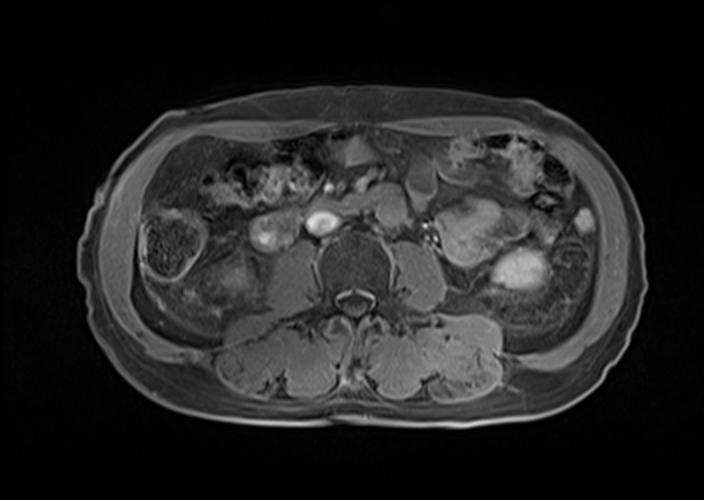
Hepatobiliary-phase MRI of the liver with Gd-EOB-DTPA, axial slice.
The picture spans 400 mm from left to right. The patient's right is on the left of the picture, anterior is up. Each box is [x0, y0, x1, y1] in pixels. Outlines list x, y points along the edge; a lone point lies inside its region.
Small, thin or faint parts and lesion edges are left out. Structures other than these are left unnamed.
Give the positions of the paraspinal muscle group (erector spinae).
Right paraspinal muscle group (erector spinae): [220, 330, 343, 397]. The left paraspinal muscle group (erector spinae) lies at [366, 332, 497, 401].